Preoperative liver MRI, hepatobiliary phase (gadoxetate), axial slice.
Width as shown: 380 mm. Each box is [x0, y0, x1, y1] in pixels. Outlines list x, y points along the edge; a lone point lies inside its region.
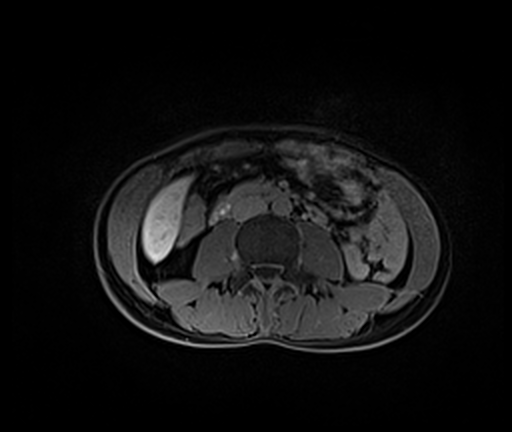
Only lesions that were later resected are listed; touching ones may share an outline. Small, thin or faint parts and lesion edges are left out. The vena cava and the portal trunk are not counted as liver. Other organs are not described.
{"liver": "[144, 180, 189, 261]", "right back muscle group (paraspinal)": "[172, 288, 255, 335]", "left back muscle group (paraspinal)": "[276, 294, 367, 339]"}
This slice passes through no resected lesion.